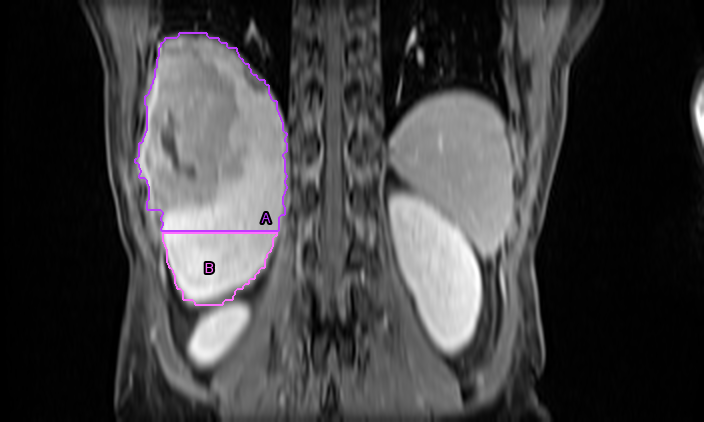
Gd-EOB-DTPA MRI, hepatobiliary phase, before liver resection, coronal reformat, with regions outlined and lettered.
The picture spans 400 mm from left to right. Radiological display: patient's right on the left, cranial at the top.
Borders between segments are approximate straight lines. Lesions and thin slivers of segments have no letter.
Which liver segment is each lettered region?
A: S7
B: S6